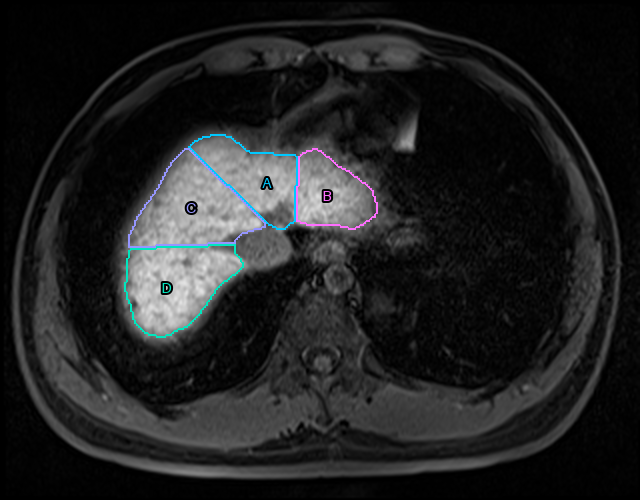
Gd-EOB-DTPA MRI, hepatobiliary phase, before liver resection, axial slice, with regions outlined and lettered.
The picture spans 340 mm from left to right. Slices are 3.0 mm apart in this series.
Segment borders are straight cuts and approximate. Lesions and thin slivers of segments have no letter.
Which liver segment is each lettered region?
A: S4
B: S2
C: S8
D: S7